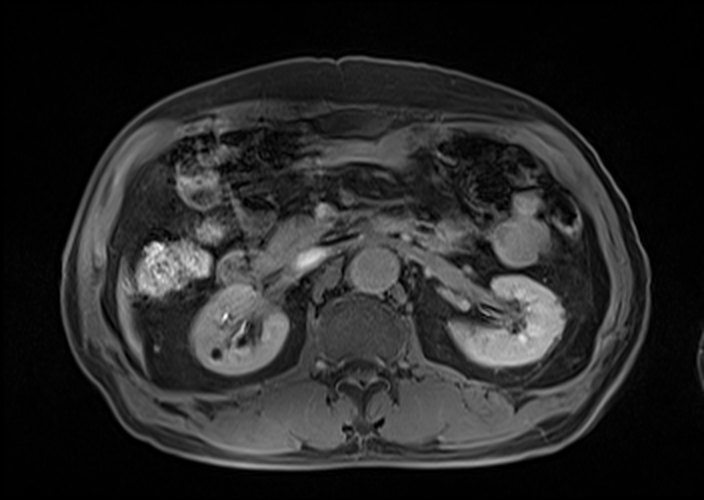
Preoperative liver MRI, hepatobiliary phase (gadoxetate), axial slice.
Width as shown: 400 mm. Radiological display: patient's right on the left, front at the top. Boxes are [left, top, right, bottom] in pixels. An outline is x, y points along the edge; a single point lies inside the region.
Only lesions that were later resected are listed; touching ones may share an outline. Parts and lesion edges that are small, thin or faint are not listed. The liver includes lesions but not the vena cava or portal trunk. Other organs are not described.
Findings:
- Right back muscle group (paraspinal): [208, 386, 357, 455]
- Left back muscle group (paraspinal): [370, 384, 517, 447]
No resected lesion lies on this slice.